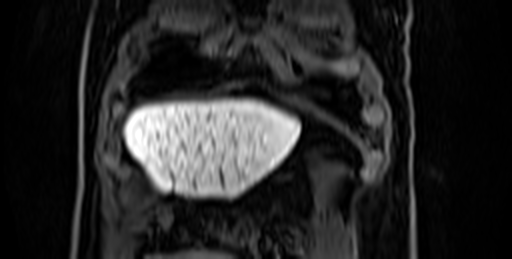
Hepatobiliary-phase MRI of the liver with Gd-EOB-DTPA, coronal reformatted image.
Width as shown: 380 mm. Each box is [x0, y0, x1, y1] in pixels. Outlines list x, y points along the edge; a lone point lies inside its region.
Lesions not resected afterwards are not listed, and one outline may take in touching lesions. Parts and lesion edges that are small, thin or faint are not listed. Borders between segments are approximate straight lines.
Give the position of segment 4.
Outline 167,101 195,101 195,104 187,110 183,120 177,122 171,134 167,150 171,154 169,160 173,171 171,185 161,185 150,167 128,148 124,130 135,109 141,109 143,105 165,105.
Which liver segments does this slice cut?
Segments 2, 3 and 4.
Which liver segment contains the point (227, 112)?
Segment 2.
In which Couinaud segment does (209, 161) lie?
Segment 3.